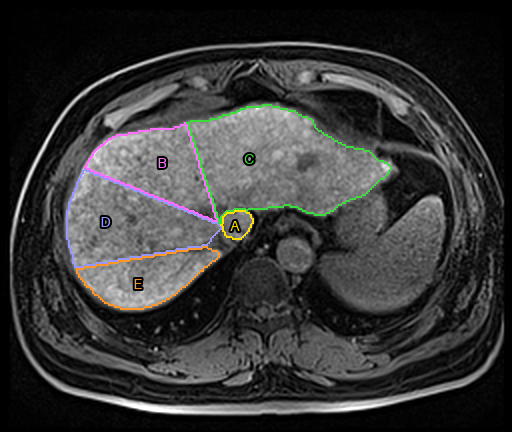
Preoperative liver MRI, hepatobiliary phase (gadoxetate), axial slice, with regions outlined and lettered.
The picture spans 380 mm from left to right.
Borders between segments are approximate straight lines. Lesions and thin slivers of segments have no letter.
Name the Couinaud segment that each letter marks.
A: segment I (caudate lobe)
B: segment IV (left medial section)
C: segment II (left lateral section, superior)
D: segment VIII (right anterior section, superior)
E: segment VII (right posterior section, superior)